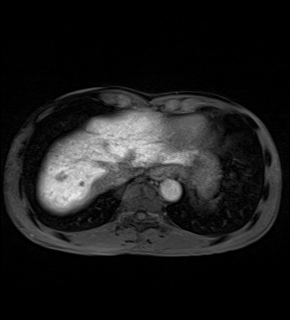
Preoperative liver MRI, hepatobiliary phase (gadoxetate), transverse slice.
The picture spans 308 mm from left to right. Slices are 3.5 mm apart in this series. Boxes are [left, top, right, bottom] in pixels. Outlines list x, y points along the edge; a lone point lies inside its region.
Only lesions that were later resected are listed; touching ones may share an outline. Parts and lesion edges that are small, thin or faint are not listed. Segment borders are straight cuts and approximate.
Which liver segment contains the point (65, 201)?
S7.
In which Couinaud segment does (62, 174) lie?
S8.
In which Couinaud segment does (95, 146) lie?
S4.
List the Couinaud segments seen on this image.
S2, S4, S7 and S8.
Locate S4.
Outline 98,119 105,120 117,160 115,162 108,163 104,166 54,153 58,145 79,133 85,132 90,124.
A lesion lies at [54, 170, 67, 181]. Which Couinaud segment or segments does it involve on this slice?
S8.